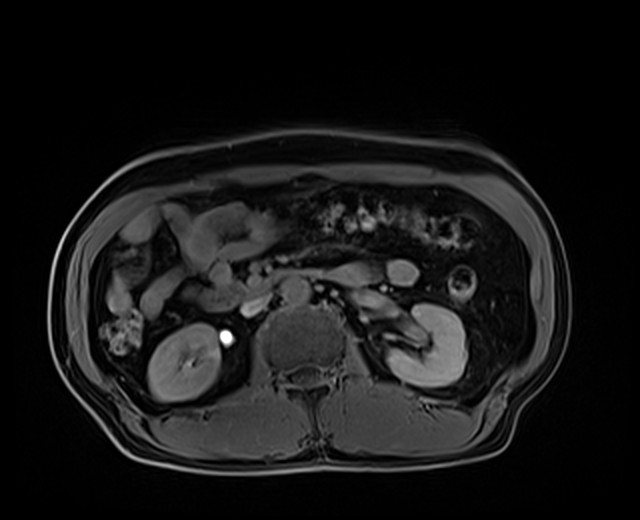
Hepatobiliary-phase MRI of the liver with Gd-EOB-DTPA, transverse slice.
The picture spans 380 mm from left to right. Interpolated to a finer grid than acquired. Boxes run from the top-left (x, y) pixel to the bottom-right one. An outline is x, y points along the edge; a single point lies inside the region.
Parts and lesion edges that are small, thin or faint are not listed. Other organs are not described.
The right paraspinal muscle group (erector spinae) occupies (164, 400) to (305, 457). The left paraspinal muscle group (erector spinae) occupies (316, 388) to (471, 453).